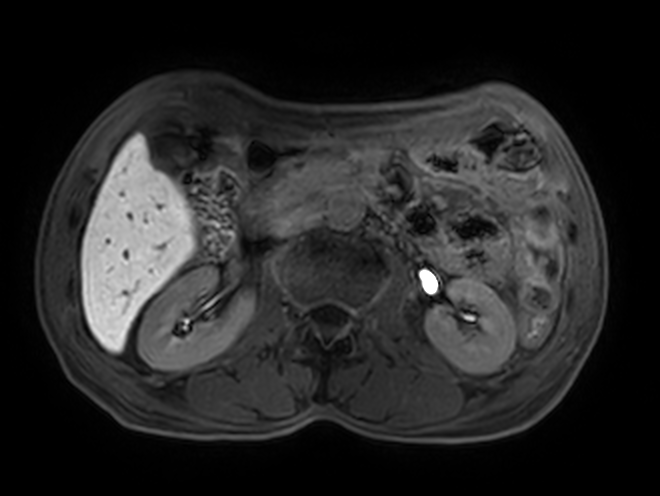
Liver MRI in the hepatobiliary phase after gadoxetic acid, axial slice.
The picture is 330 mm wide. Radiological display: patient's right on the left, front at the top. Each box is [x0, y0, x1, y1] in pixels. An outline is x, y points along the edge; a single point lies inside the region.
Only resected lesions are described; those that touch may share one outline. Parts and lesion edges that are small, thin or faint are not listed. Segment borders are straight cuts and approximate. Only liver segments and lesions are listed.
On this slice:
- Segment V: (139, 216)
- Segment VI: (113, 292)
This slice passes through no resected lesion.